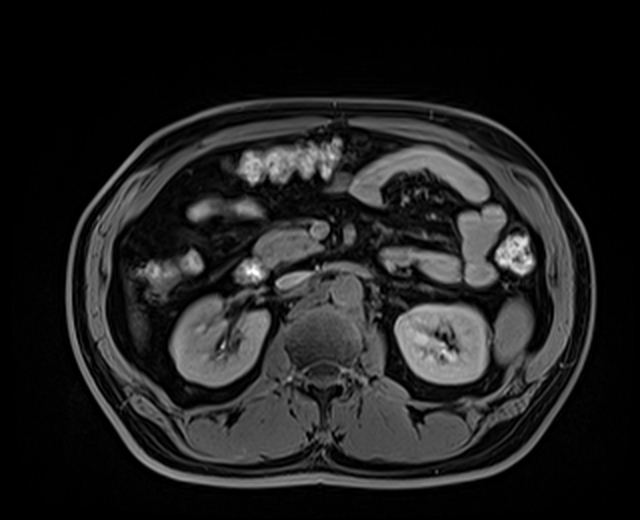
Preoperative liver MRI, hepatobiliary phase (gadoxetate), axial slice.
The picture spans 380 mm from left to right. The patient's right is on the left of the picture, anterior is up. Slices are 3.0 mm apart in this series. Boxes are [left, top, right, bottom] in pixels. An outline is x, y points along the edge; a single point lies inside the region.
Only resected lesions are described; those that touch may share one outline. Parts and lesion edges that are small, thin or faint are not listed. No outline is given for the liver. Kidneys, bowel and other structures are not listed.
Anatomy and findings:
- Spleen: [496, 306, 529, 359]
- Right back muscle group (paraspinal): [186, 394, 317, 459]
- Left back muscle group (paraspinal): [332, 392, 467, 459]